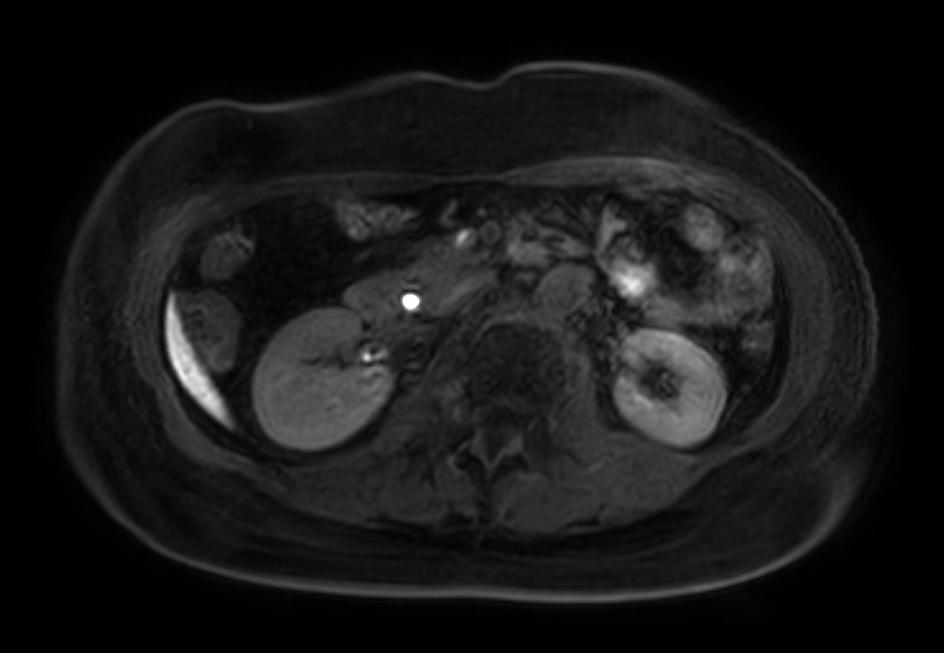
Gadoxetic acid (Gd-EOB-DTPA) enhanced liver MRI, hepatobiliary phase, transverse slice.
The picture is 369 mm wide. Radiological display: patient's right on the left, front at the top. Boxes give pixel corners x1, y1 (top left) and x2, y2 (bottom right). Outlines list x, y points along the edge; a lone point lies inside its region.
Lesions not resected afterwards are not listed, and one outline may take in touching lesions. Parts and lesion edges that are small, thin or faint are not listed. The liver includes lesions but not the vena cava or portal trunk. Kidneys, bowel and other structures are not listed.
The liver lies at outline 170,313 178,323 191,360 218,401 219,410 217,412 210,409 191,391 173,362 167,338 167,320.
No resected lesion lies on this slice.